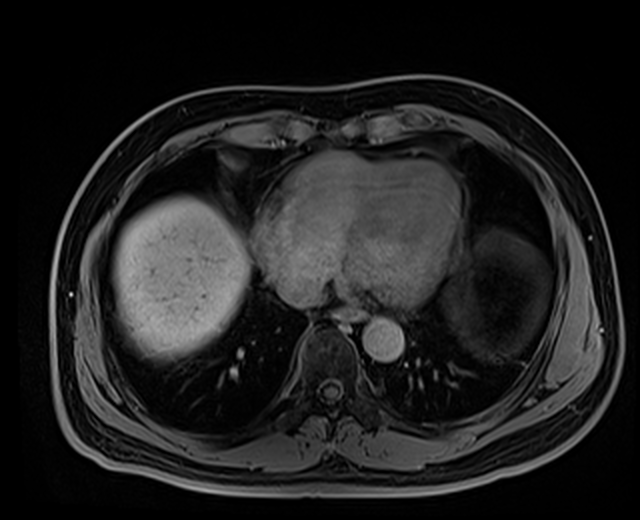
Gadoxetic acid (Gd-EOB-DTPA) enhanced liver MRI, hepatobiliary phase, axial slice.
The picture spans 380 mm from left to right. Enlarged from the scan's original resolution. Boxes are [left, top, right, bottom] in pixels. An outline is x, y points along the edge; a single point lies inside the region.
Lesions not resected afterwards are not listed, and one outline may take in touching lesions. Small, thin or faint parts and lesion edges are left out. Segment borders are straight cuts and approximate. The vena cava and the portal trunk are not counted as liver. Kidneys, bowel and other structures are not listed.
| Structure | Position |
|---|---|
| liver | [116, 198, 247, 355] |
This slice passes through no resected lesion.